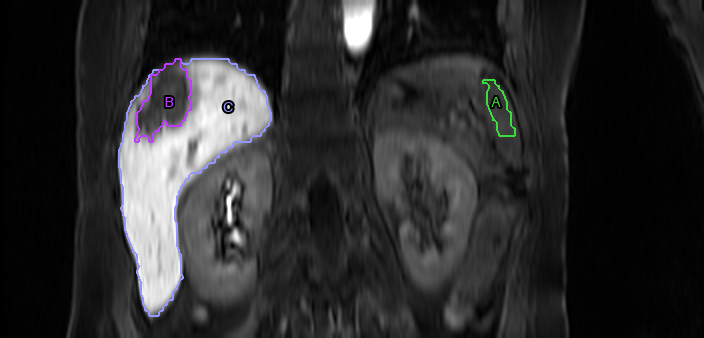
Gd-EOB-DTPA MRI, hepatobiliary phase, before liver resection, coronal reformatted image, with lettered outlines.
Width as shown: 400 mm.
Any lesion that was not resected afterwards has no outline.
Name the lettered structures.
A: spleen
B: lesion (later resected)
C: liver